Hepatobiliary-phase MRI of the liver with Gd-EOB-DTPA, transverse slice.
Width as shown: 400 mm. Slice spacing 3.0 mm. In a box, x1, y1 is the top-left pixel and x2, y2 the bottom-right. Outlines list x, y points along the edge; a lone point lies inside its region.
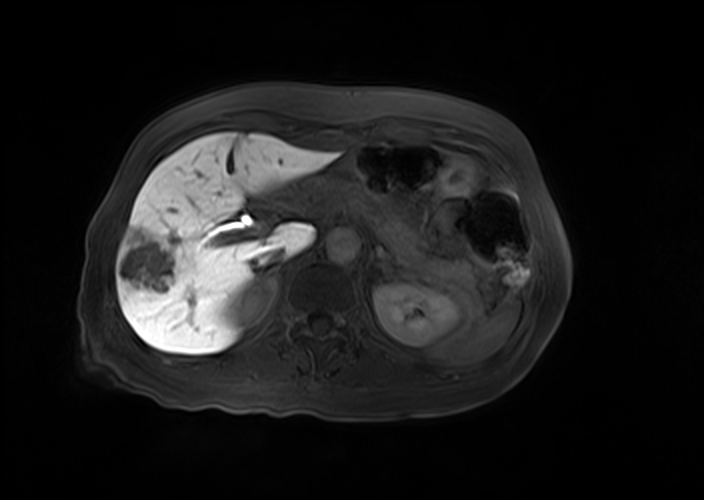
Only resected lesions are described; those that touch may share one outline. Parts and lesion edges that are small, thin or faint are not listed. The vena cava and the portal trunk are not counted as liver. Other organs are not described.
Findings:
- Liver: outline 218,132 269,134 304,150 341,153 303,177 244,193 243,205 207,234 212,246 233,246 265,240 286,222 315,226 315,239 293,257 280,247 247,260 249,285 225,304 225,317 237,326 235,341 215,353 162,351 124,317 116,248 154,168
- Spleen: outline 508,312 515,314 515,321 509,335 501,345 481,357 468,357 467,359 460,357 460,350 464,346 475,340 484,330 493,326
- Right paraspinal musculature: (260, 359)
- Left paraspinal musculature: (370, 368)
- Liver lesion: outline 136,232 145,234 148,240 159,242 175,260 173,281 163,293 156,293 143,285 128,285 120,277 122,258 130,249 128,240; measuring 38 mm on this slice; darker than the surrounding parenchyma